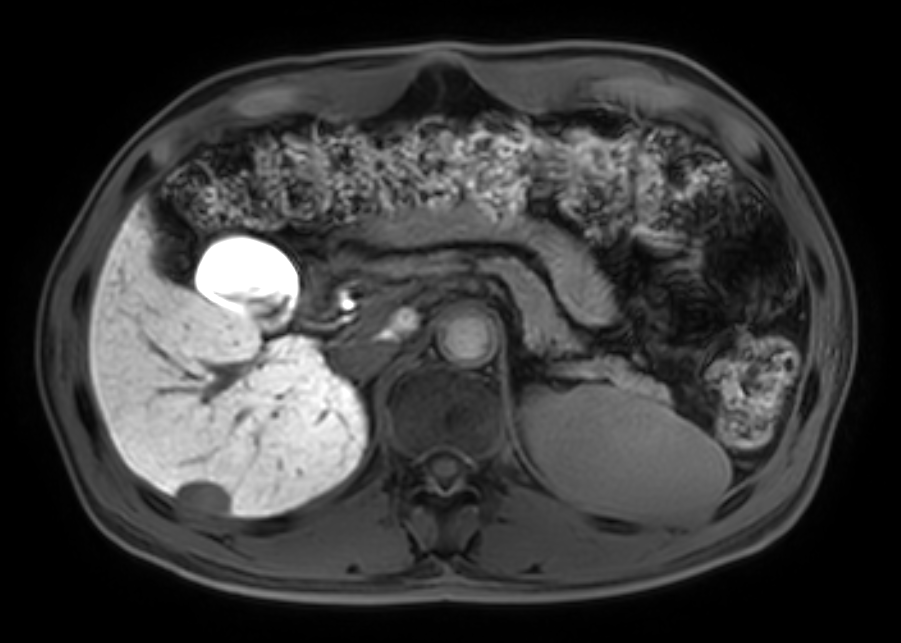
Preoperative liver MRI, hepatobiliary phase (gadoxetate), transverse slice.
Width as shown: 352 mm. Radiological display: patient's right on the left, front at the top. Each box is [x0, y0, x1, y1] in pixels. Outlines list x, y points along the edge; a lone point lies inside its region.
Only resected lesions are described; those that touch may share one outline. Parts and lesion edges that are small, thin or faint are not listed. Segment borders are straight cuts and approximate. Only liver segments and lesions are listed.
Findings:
- Segment 4: outline 144,198 149,198 149,243 151,249 117,235 127,220 129,212 139,200
- Segment 5: outline 117,236 151,250 168,283 210,303 243,311 265,344 286,337 309,341 327,368 102,410 90,370 89,330 99,278
- Segment 6: outline 324,369 351,389 359,406 364,423 359,458 329,488 268,515 222,514 179,501 125,462 102,412